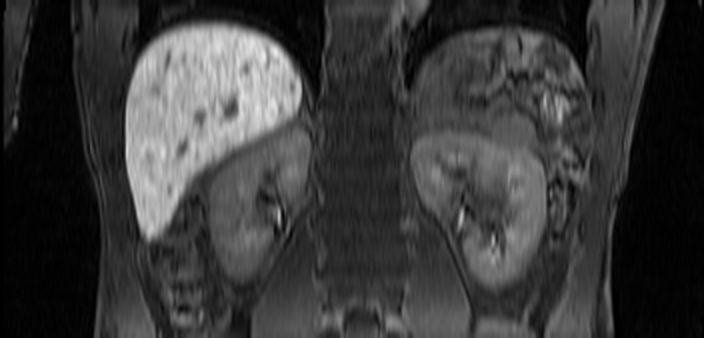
Preoperative liver MRI, hepatobiliary phase (gadoxetate), coronal reconstruction from the axial series.
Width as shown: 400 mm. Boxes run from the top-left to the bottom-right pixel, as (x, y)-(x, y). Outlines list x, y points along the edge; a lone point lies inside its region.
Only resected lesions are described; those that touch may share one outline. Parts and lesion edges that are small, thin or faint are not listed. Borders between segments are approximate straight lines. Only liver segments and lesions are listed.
S6 lies at outline (126, 132) (263, 135) (197, 173) (165, 236) (147, 242) (136, 225) (136, 207) (126, 178). S7 occupies outline (203, 21) (262, 32) (283, 48) (303, 85) (303, 104) (297, 107) (297, 114) (272, 131) (126, 131) (128, 85) (146, 48) (165, 32) (176, 32) (179, 26) (201, 26).